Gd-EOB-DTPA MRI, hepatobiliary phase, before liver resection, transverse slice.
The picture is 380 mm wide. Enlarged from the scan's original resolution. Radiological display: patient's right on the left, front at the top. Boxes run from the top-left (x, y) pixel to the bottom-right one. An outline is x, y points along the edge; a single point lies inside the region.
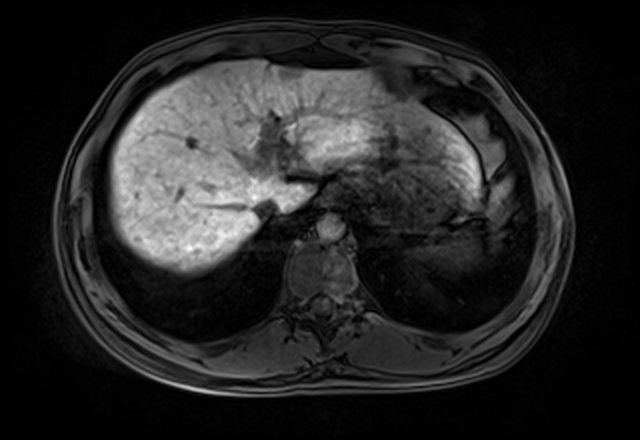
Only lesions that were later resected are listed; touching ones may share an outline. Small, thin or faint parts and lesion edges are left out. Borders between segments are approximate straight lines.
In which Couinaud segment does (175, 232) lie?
Segment VII.
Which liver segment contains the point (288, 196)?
Segment I.
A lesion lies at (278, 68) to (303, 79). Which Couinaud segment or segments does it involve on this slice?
Segment III.
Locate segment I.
(264, 178) to (313, 211).
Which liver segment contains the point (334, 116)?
Segment III.
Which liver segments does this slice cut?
Segments I, III, IV, VII and VIII.